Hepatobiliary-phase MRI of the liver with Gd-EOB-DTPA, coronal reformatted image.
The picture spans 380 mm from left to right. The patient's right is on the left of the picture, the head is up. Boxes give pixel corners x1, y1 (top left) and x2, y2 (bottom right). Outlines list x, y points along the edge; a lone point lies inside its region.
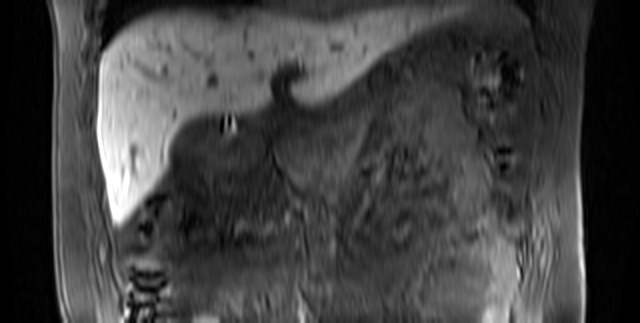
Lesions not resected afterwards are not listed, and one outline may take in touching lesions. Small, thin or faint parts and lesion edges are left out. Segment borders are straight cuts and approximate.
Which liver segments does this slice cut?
Segments II, III, IV, V and VIII.
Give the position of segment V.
Outline 99,112 199,113 198,117 187,117 179,124 169,144 167,167 161,178 155,180 125,219 114,219 112,213 98,147.
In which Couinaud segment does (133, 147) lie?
Segment V.
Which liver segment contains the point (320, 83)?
Segment III.
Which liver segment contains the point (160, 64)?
Segment VIII.